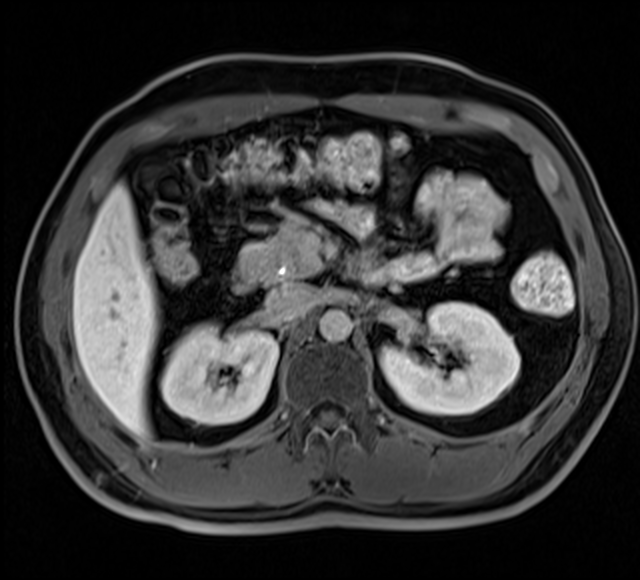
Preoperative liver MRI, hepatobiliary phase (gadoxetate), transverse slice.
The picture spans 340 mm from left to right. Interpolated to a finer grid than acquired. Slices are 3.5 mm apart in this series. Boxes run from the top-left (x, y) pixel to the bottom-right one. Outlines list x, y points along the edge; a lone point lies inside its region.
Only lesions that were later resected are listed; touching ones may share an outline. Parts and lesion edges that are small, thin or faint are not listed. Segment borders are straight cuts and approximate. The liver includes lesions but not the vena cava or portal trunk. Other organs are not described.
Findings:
- Liver: (74, 186) to (153, 433)
- Right back muscle group (paraspinal): (154, 442) to (329, 505)
- Left back muscle group (paraspinal): (342, 436) to (507, 501)
This slice passes through no resected lesion.